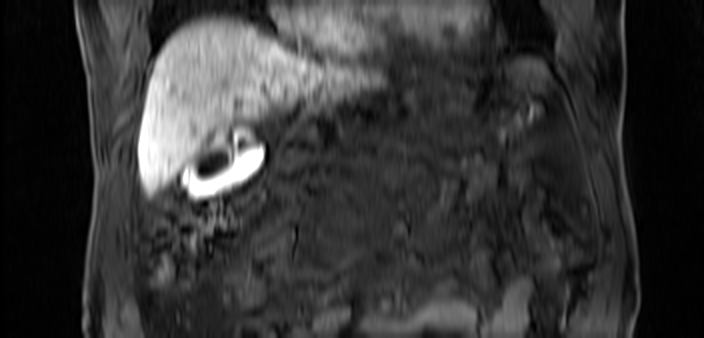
Liver MRI in the hepatobiliary phase after gadoxetic acid, coronal reconstruction from the axial series.
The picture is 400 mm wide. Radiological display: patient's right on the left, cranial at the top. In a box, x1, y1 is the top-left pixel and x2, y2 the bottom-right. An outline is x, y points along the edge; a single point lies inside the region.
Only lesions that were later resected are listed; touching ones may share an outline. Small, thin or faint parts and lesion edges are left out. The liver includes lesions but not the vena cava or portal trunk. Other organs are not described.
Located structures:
- Liver: outline 211,16 246,21 261,37 307,63 374,69 381,83 340,99 323,99 320,105 297,99 259,120 215,126 172,179 158,189 145,189 138,143 156,59 175,32